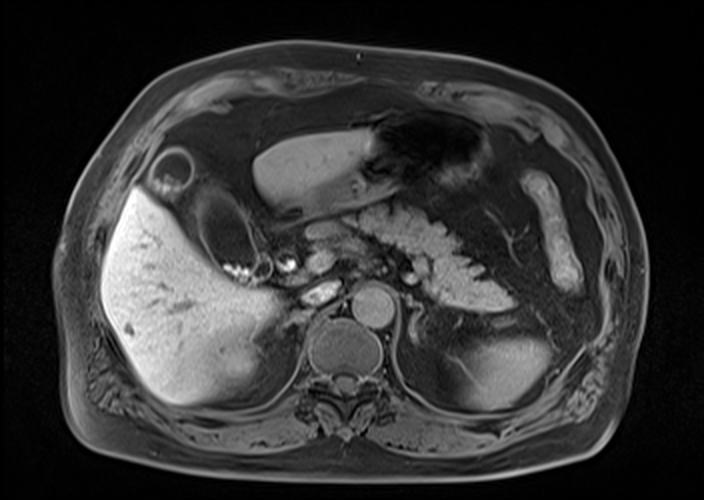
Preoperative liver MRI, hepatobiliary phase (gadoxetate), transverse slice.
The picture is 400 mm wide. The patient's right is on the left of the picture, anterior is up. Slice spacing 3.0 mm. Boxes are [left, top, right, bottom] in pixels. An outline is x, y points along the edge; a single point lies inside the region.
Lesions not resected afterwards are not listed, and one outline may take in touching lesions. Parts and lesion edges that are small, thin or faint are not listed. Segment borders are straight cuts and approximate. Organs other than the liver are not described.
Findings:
- Segment III: (289, 171)
- Segment V: (150, 259)
- Segment VI: (173, 348)
No resected lesion lies on this slice.